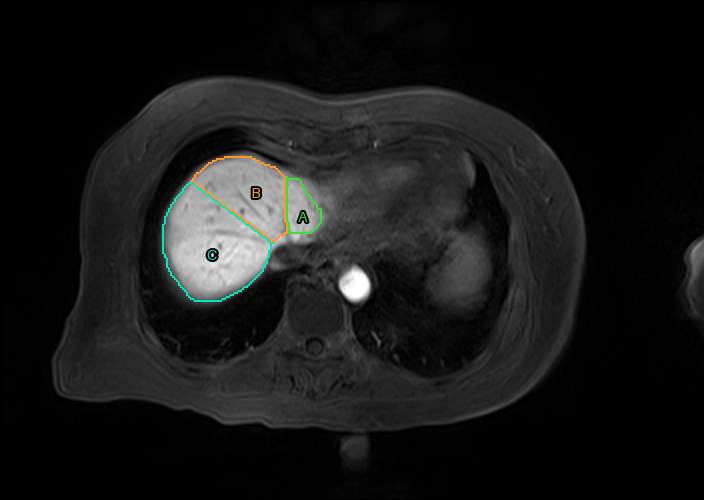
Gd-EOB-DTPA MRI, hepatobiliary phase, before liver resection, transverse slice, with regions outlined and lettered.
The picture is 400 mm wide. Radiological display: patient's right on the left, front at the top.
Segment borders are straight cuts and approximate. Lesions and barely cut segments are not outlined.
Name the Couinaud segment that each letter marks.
A: segment 2
B: segment 4
C: segment 8